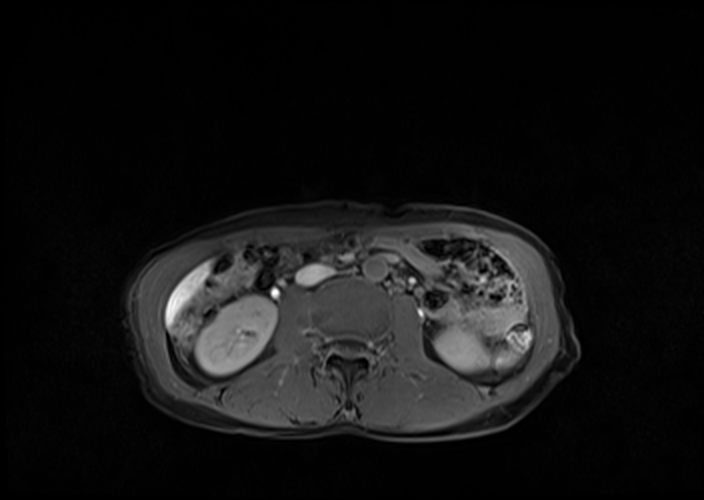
Preoperative liver MRI, hepatobiliary phase (gadoxetate), axial image.
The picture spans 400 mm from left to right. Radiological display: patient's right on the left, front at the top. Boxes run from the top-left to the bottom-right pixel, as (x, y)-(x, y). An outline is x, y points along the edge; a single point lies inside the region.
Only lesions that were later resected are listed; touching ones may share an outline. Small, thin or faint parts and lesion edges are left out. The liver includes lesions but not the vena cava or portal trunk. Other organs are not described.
The liver lies at outline (204, 260) (211, 260) (211, 271) (205, 278) (205, 285) (185, 307) (181, 308) (179, 315) (176, 315) (173, 318) (173, 323) (171, 325) (166, 325) (166, 304) (168, 303) (170, 294) (178, 287) (178, 284). The right paraspinal muscle group (erector spinae) is seen at outline (298, 370) (305, 370) (310, 380) (316, 374) (323, 374) (330, 382) (335, 382) (335, 411) (327, 419) (260, 421) (228, 411) (222, 403) (226, 390) (234, 384) (250, 378) (265, 378) (276, 372). The left paraspinal muscle group (erector spinae) lies at outline (388, 374) (410, 382) (439, 378) (461, 384) (471, 392) (475, 405) (465, 413) (427, 425) (366, 423) (358, 409) (360, 400) (356, 386) (370, 380) (383, 380).
No resected lesion lies on this slice.